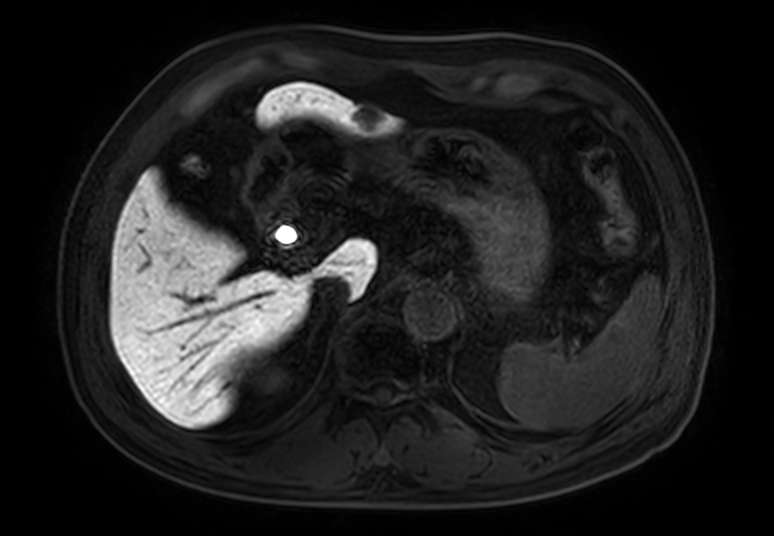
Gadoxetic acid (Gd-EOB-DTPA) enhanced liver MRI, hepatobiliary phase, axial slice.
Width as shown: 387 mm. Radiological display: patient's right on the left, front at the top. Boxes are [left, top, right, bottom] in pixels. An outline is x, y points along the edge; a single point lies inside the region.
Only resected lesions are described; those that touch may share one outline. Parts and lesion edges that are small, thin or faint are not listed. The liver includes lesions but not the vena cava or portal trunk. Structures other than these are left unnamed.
Liver: outline 154,166 188,222 233,244 241,256 236,280 258,272 311,276 348,242 371,244 377,258 373,279 357,297 339,277 311,280 303,313 233,360 223,378 223,413 213,423 184,425 158,413 124,371 114,345 114,242 136,186 and box [260, 84, 393, 137]. The spleen lies at outline 650,276 659,280 659,307 649,351 625,393 605,413 581,425 528,425 506,411 496,378 508,348 535,346 542,352 581,354 606,329 630,297 632,286.
No resected lesion lies on this slice.